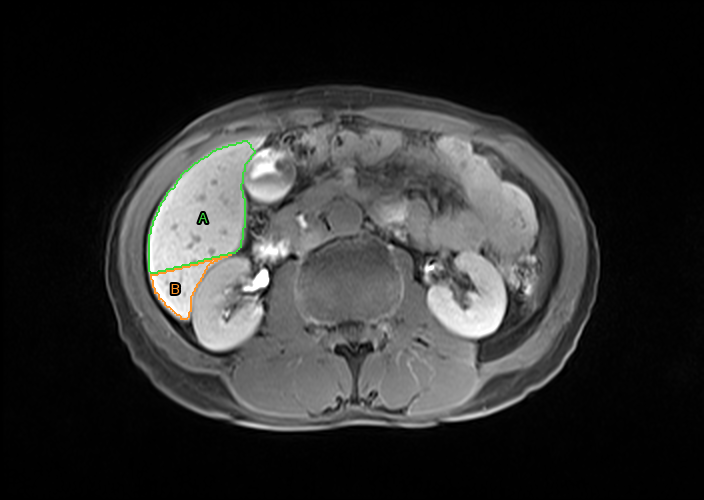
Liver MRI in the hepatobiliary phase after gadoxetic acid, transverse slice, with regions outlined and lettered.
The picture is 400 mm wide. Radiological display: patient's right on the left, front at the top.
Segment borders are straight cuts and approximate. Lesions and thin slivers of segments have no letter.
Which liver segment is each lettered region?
A: segment 5
B: segment 6